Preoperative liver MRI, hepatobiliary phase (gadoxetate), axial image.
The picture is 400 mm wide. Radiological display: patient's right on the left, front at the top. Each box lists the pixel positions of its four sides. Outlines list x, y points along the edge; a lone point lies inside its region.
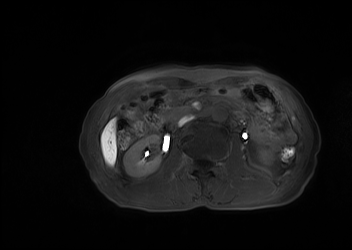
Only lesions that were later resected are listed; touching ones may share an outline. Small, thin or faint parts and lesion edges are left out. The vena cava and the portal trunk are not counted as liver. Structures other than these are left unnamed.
The liver occupies left=101, top=117, right=115, bottom=165. The right paraspinal muscle group (erector spinae) lies at (166, 189). The left paraspinal muscle group (erector spinae) lies at (242, 191).
This slice passes through no resected lesion.